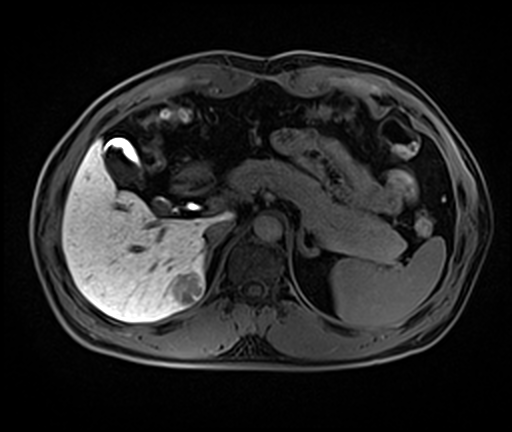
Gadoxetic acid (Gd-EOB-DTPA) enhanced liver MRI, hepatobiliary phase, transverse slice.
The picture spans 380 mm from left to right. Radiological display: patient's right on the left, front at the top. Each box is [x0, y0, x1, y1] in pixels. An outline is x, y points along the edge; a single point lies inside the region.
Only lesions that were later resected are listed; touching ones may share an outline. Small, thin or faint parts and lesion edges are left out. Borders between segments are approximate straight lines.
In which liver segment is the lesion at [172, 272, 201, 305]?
Couinaud segment VI.
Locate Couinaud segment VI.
Outline 198,238 203,238 201,295 187,307 153,321 124,321 108,315 78,289 70,271 70,266.
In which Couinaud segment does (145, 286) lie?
Couinaud segment VI.
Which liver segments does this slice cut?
Couinaud segments V and VI.
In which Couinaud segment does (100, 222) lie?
Couinaud segment V.
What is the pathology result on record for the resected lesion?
Hepatocellular carcinoma.